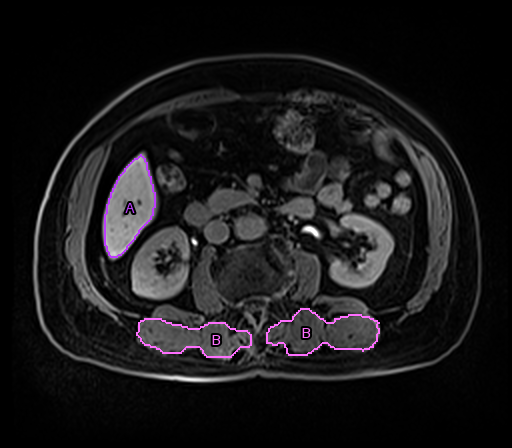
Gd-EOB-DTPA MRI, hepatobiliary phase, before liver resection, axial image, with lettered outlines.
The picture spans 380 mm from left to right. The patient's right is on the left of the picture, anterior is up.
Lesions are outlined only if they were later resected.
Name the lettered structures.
A: liver
B: back muscle group (paraspinal)